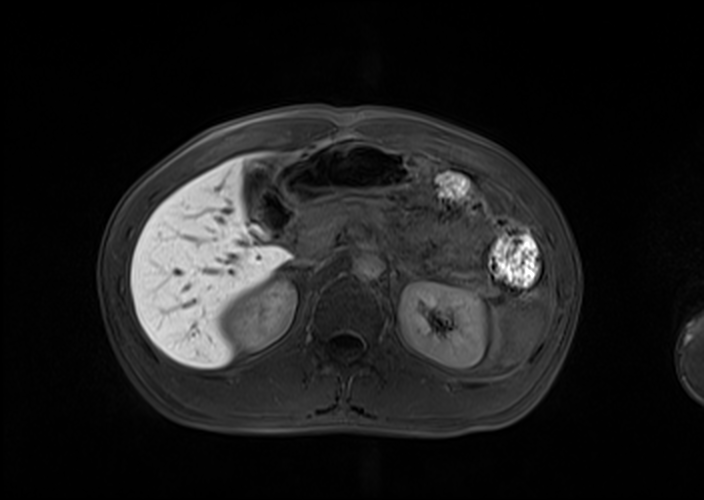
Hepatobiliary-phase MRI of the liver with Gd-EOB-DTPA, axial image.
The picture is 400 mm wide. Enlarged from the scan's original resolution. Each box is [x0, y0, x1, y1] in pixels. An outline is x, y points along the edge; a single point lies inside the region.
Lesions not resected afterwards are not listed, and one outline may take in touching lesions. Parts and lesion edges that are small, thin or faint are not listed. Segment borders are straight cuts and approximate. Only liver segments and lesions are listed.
{"S4": "outline 232,158 243,160 243,215 216,203 207,193 190,185 198,176", "S5": "outline 186,182 207,194 216,204 237,214 254,246 275,246 287,250 291,257 267,271 132,277 130,264 148,218", "S6": "outline 268,270 273,272 269,279 244,293 223,314 221,331 233,346 233,359 227,367 194,369 178,363 152,343 136,317 132,278"}